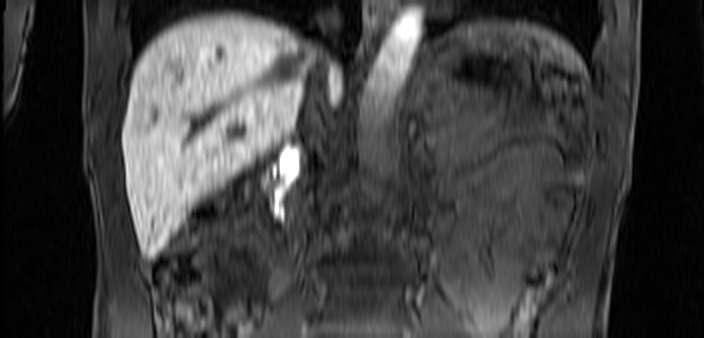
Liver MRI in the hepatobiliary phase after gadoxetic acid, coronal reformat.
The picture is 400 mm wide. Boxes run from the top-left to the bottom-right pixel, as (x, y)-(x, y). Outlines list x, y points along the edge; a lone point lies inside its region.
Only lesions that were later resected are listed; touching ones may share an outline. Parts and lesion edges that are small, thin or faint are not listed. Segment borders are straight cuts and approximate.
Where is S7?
Outline (126, 111) (148, 111) (151, 116) (188, 116) (190, 121) (204, 121) (205, 125) (193, 126) (191, 131) (122, 131) and outline (269, 21) (271, 22) (272, 26) (282, 26) (285, 32) (292, 32) (293, 40) (298, 42) (299, 46) (283, 47) (282, 43) (284, 38) (282, 36) (271, 36) (266, 30).
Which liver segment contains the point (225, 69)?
S8.
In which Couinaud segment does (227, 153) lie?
S5.
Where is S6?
Outline (122, 132) (205, 132) (195, 141) (207, 143) (206, 147) (197, 149) (201, 154) (199, 167) (205, 170) (197, 175) (197, 183) (207, 194) (202, 200) (193, 202) (187, 220) (163, 247) (145, 247) (142, 253) (126, 194).
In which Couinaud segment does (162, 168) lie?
S6.
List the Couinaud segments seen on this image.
S1, S5, S6, S7 and S8.